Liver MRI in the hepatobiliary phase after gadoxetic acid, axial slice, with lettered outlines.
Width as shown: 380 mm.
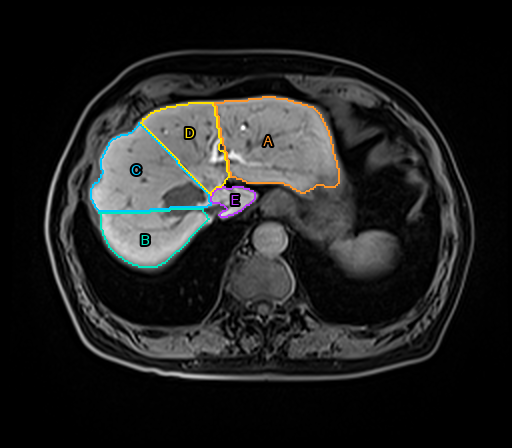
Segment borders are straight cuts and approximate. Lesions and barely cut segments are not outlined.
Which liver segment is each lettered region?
A: segment 2
B: segment 7
C: segment 8
D: segment 4
E: segment 1